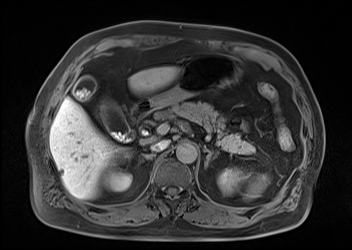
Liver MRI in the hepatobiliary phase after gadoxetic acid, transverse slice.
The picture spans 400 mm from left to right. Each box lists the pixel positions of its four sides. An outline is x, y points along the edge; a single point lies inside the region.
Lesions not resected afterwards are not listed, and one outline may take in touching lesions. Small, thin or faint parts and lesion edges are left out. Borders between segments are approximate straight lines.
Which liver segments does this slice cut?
S3, S5 and S6.
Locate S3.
Outline (163, 66) (178, 66) (180, 69) (178, 76) (169, 84) (151, 93) (132, 92) (127, 87) (127, 78) (136, 72).
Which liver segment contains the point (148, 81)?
S3.
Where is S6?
Outline (51, 151) (131, 151) (131, 152) (128, 155) (117, 156) (111, 161) (100, 177) (97, 196) (93, 199) (84, 200) (73, 195) (65, 187).